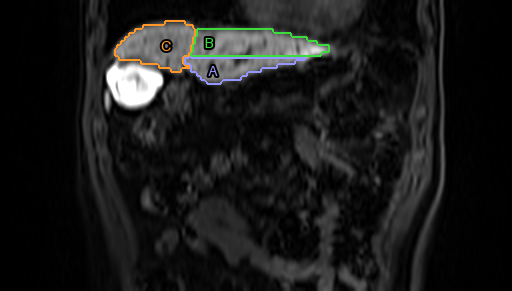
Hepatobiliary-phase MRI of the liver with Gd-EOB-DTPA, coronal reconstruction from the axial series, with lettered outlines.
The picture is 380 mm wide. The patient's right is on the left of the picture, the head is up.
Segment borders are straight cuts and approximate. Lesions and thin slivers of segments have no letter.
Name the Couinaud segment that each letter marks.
A: Couinaud segment III
B: Couinaud segment II
C: Couinaud segment IV